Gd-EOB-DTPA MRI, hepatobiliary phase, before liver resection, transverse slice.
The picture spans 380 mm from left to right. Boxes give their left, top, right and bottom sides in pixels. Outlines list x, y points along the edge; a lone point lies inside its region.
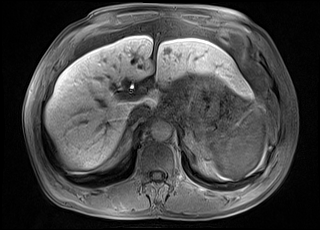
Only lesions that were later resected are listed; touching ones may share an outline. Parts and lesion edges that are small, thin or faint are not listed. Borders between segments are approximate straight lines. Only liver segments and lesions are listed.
Segment I: (152, 99). Segment III lies at (175, 58). Segment IV lies at (139, 48). Segment V lies at (90, 76). Segment VI is seen at (85, 131).